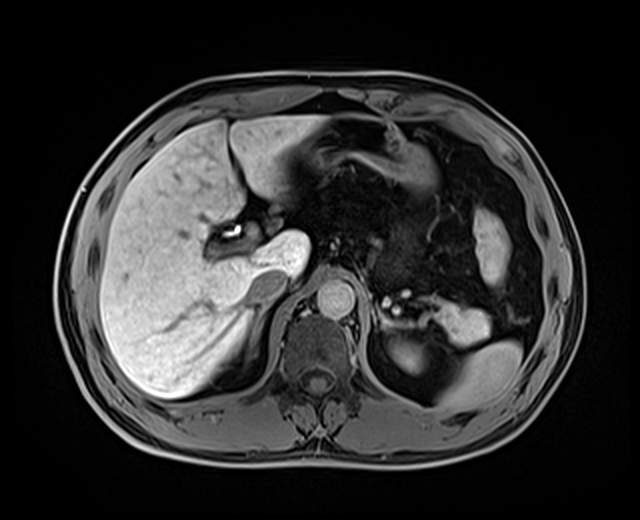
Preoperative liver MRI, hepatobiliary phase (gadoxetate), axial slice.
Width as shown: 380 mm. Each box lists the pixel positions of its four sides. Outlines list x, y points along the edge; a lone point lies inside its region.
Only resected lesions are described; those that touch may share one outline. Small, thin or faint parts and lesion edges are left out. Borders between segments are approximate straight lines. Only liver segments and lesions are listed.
{"segment I (caudate lobe)": "outline (286, 230) (299, 230) (309, 240) (309, 253) (303, 269) (297, 275) (288, 275) (277, 269) (256, 275) (250, 263) (252, 254)", "segment III (left lateral section, inferior)": "outline (300, 114) (321, 116) (321, 121) (311, 133) (279, 156) (281, 189) (275, 195) (254, 191) (234, 153) (230, 128) (242, 120)", "segment IV (left medial section)": "outline (212, 120) (223, 122) (227, 128) (227, 153) (243, 194) (239, 211) (221, 221) (210, 217) (144, 169) (154, 154) (176, 136)", "segment V (right anterior section, inferior)": "outline (142, 168) (215, 220) (209, 224) (201, 244) (201, 255) (210, 264) (232, 258) (249, 260) (255, 277) (247, 291) (102, 319) (100, 290) (110, 226) (126, 186)", "segment VI (right posterior section, inferior)": "outline (238, 292) (245, 292) (239, 303) (247, 310) (247, 323) (241, 339) (213, 373) (185, 395) (162, 397) (134, 383) (120, 367) (104, 333) (102, 320) (108, 318)"}
This slice passes through no resected lesion.